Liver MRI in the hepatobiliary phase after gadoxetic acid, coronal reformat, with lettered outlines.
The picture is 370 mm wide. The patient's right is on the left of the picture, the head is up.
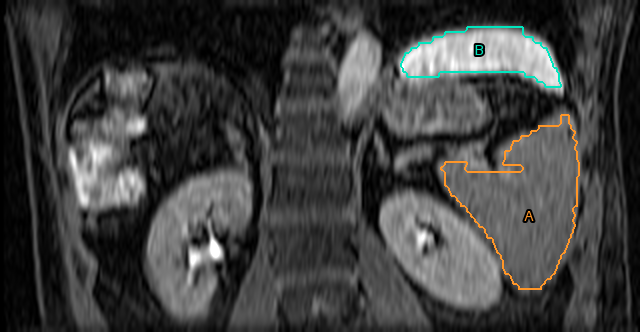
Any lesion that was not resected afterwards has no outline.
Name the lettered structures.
A: spleen
B: liver